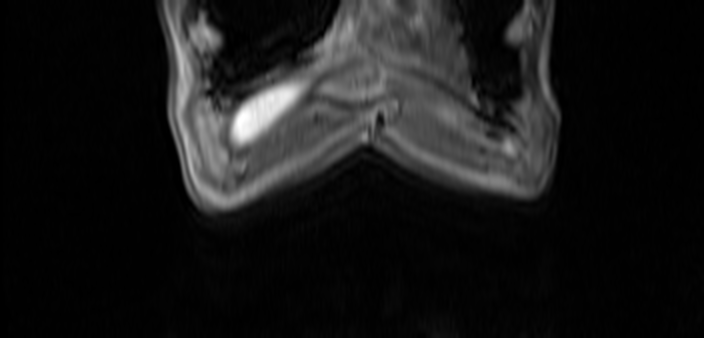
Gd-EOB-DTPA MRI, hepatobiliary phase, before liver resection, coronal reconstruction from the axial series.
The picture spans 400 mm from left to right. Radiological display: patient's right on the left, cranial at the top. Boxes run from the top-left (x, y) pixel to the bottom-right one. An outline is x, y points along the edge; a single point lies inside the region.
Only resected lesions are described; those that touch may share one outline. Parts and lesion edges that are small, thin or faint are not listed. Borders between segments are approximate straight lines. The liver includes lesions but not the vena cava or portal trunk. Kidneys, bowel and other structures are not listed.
The liver lies at outline 265,90 298,90 299,93 289,114 281,117 280,126 275,126 266,136 257,136 254,142 241,142 232,130 238,112 245,100 252,100.
No resected lesion lies on this slice.